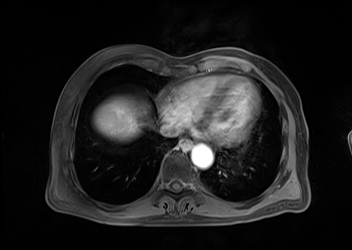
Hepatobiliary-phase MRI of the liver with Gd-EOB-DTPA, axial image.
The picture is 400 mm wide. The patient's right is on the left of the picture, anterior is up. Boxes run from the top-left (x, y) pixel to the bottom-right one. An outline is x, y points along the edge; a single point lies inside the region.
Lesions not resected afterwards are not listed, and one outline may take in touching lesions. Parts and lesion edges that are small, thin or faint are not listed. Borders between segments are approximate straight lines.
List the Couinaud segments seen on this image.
Segments 4 and 8.
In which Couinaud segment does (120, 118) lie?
Segment 8.
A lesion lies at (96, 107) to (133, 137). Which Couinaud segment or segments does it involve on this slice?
Segment 8.